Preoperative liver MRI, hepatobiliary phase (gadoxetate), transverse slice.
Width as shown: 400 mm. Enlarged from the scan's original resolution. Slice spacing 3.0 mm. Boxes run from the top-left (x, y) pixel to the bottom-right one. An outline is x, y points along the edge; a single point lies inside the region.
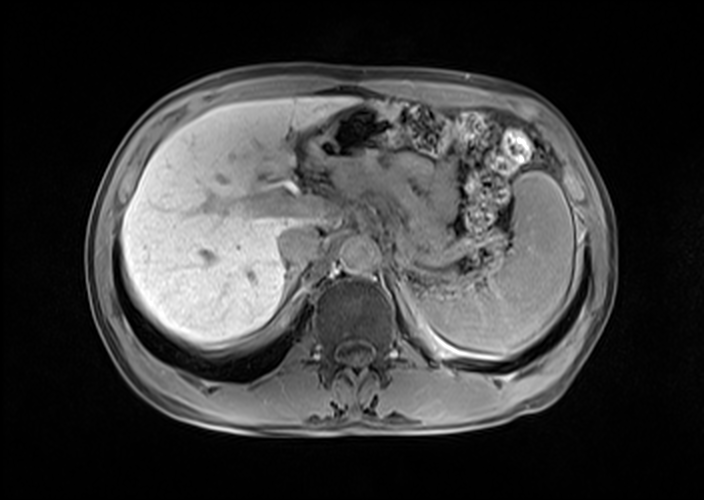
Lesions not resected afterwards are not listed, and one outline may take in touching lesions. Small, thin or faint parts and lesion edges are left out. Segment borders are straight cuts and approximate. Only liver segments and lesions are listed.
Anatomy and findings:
- S1: outline 324,206 331,206 333,211 341,216 339,227 331,231 321,227 300,227 300,218 305,218 310,208 319,210
- S3: outline 292,96 355,96 361,98 361,103 342,107 329,117 306,125 301,131 292,131 288,109 288,98
- S4: outline 284,98 287,98 289,110 285,147 289,148 295,167 291,168 291,173 270,175 261,184 261,195 178,129 212,108 236,102
- S5: outline 176,128 263,196 276,212 293,216 299,227 288,227 277,236 275,243 128,279 122,231 126,212 158,144
- S6: outline 276,242 277,253 285,262 285,283 279,309 271,319 239,339 196,343 180,337 169,325 150,315 132,283 138,278
No resected lesion lies on this slice.